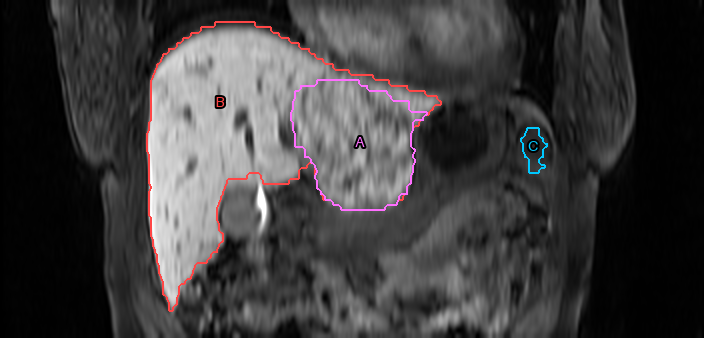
Hepatobiliary-phase MRI of the liver with Gd-EOB-DTPA, coronal reformatted image, with lettered outlines.
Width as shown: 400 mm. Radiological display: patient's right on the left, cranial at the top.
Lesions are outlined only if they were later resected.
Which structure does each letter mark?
A: liver lesion (later resected)
B: liver
C: spleen